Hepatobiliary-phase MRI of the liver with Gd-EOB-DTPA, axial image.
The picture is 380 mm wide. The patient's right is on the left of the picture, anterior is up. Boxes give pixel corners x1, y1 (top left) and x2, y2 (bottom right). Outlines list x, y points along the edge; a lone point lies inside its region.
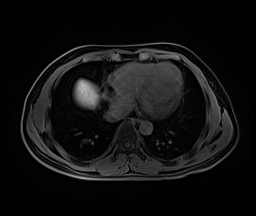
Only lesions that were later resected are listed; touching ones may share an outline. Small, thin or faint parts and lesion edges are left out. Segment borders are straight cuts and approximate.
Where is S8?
Outline 78,82 79,84 97,96 98,102 95,106 88,107 82,105 75,99 75,87.
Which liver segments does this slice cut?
S4 and S8.
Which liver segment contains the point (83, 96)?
S8.
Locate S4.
Outline 81,79 89,81 96,88 97,92 98,93 97,95 96,95 93,92 92,92 87,88 86,88 83,85 82,85 80,83 79,83 78,81.